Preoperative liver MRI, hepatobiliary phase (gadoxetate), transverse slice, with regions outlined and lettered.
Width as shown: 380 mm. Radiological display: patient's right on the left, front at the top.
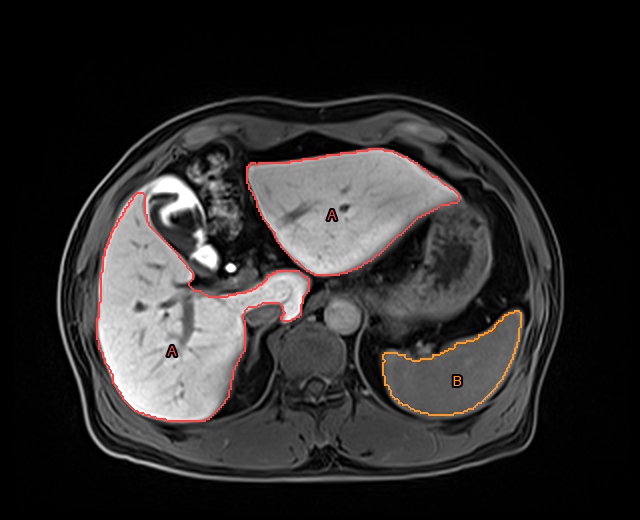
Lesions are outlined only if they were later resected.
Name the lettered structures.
A: liver
B: spleen